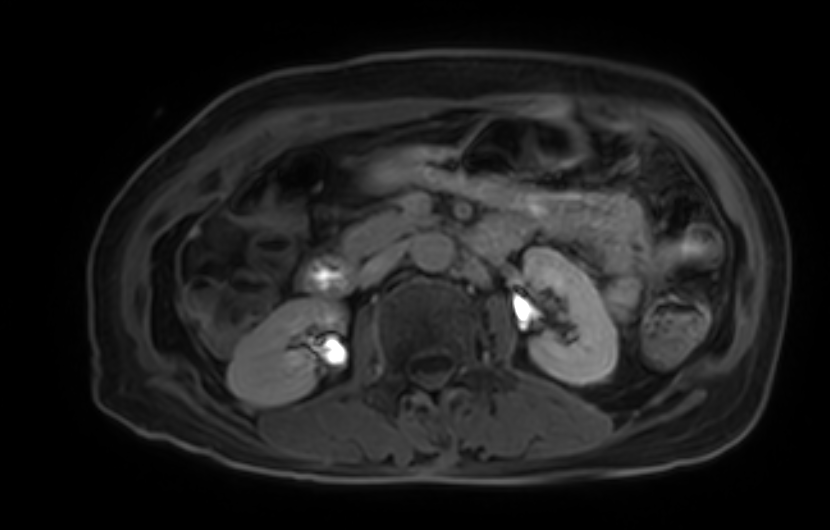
Hepatobiliary-phase MRI of the liver with Gd-EOB-DTPA, axial image.
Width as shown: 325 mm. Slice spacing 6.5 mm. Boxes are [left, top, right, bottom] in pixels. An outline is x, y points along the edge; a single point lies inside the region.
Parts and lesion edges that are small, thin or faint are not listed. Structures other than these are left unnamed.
Right back muscle group (paraspinal): outline 342,404 374,412 390,427 395,420 412,419 423,427 432,452 417,449 414,458 403,464 392,451 380,455 377,462 366,455 361,461 327,461 286,452 261,434 265,415 300,415. Left back muscle group (paraspinal): outline 507,395 536,400 551,409 598,412 609,421 610,432 577,451 531,459 526,453 482,458 488,452 482,443 461,448 463,440 451,418 477,403 485,403 495,418 496,402.